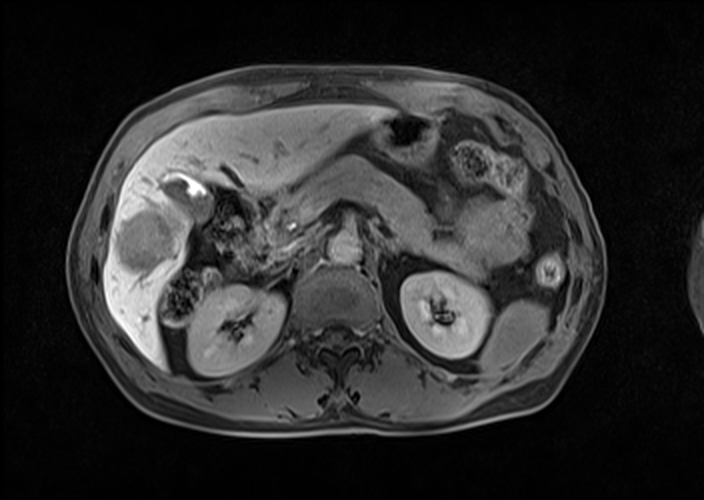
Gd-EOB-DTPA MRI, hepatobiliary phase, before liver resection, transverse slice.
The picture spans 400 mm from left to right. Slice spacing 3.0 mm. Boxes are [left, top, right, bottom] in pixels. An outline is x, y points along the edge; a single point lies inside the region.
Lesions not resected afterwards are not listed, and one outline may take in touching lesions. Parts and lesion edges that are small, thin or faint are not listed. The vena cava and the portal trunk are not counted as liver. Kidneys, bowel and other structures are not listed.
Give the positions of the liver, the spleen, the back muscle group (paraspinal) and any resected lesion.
The liver is seen at outline 312,104 389,106 395,115 356,133 273,195 250,191 235,171 229,176 231,187 185,169 164,169 157,176 159,187 193,220 187,257 157,296 157,335 167,360 167,369 158,369 112,319 102,291 102,270 110,251 108,232 126,176 152,144 190,120 237,118 238,114. The spleen occupies [480, 304, 545, 369]. The right back muscle group (paraspinal) occupies [212, 360, 329, 417]. The left back muscle group (paraspinal) lies at [344, 356, 457, 419]. The liver lesion is seen at [116, 210, 175, 275], 40 mm across on this slice, darker than the surrounding parenchyma.